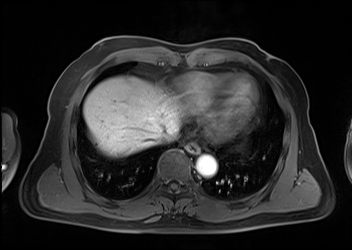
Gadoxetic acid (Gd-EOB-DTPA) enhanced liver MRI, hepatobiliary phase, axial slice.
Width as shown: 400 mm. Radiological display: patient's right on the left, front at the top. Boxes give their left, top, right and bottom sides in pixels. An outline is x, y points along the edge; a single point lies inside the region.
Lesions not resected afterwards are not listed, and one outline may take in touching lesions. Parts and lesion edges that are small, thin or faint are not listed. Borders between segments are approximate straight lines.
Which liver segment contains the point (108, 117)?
Couinaud segment VIII.
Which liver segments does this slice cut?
Couinaud segments IV, VII and VIII.
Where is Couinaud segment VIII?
Outline (101, 81) (158, 128) (160, 130) (160, 135) (155, 140) (92, 140) (83, 117) (83, 105) (87, 95).